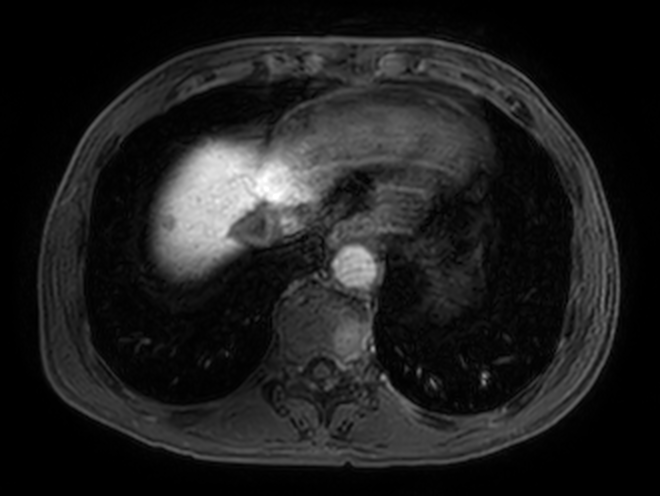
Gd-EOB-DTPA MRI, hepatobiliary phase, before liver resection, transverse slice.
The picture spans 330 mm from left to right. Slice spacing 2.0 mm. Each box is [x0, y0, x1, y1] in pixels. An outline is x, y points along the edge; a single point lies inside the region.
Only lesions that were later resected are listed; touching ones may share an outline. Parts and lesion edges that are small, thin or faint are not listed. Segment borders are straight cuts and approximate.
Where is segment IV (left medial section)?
Outline 210,142 243,146 255,152 261,199 249,209 244,209 190,161 198,148.
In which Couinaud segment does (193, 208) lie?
Segment VIII (right anterior section, superior).
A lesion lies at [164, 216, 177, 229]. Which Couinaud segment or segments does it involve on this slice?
Segment VIII.
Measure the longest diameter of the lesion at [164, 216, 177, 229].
About 7 mm.
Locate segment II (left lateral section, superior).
Outline 256,154 262,158 281,160 290,172 301,174 305,178 305,183 311,186 311,193 303,199 284,199 283,201 262,199.
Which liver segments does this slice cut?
Segments II, IV, VII and VIII.